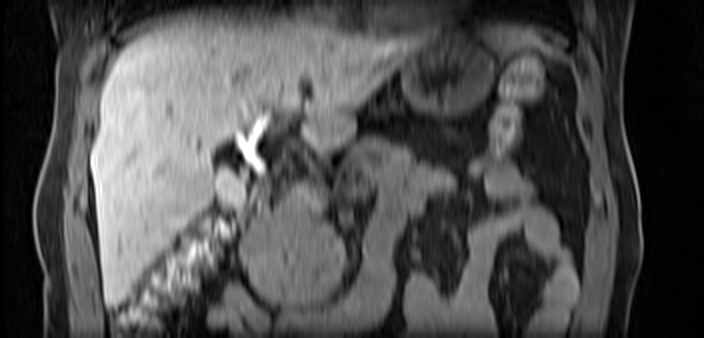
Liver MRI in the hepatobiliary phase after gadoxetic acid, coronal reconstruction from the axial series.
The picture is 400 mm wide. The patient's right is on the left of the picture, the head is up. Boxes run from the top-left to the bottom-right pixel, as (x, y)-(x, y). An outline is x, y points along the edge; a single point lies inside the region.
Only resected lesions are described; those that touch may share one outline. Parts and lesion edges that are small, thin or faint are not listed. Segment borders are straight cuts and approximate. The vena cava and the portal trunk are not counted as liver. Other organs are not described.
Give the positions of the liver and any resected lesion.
The liver occupies outline (181, 5) (266, 5) (285, 16) (340, 16) (329, 32) (437, 40) (409, 52) (351, 107) (355, 125) (336, 147) (313, 147) (302, 135) (304, 112) (282, 105) (258, 126) (218, 142) (209, 204) (173, 233) (125, 299) (107, 311) (92, 172) (100, 101) (134, 40) (124, 35) (128, 27).